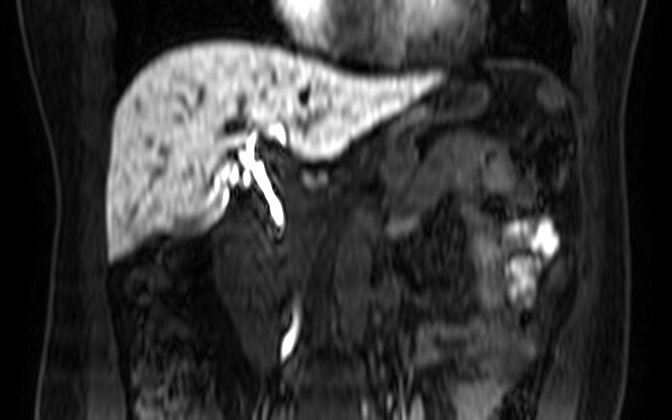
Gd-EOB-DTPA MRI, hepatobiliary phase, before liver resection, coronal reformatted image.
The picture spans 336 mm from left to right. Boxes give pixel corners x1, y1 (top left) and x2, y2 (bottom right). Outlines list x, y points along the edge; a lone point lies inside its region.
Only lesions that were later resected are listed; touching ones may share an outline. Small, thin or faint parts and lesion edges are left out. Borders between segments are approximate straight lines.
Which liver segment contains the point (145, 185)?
Segment V.
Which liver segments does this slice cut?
Segments II, III, IV, V and VIII.
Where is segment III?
Outline 292,132 365,132 365,134 351,139 330,159 305,159 292,146.
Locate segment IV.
Outline 238,40 278,48 305,60 305,91 293,126 259,127 253,137 257,146 252,151 238,151 248,134 244,131 246,121 240,115 242,73.